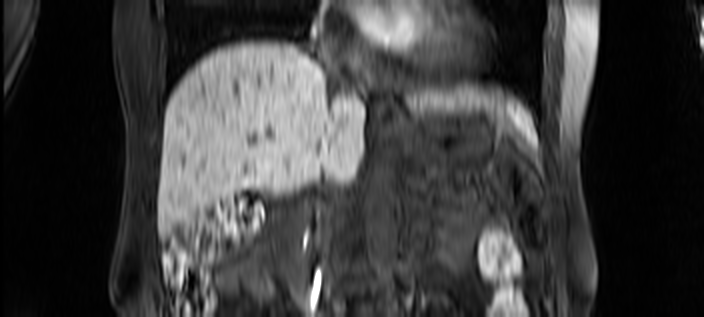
Preoperative liver MRI, hepatobiliary phase (gadoxetate), coronal reformat.
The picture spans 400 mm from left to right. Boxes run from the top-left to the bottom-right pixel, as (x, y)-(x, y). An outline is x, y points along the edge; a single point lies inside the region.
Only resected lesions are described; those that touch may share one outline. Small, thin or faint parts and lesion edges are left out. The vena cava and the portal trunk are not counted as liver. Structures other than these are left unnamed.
Liver: box (158, 42)-(365, 237) and point (419, 100) and outline (507, 106) (524, 106) (527, 111) (531, 112) (531, 120) (537, 133) (538, 147) (526, 146) (526, 138) (520, 130) (518, 122) (508, 120) (510, 112) (506, 109). The spleen is seen at (496, 153)-(545, 253).
This slice passes through no resected lesion.